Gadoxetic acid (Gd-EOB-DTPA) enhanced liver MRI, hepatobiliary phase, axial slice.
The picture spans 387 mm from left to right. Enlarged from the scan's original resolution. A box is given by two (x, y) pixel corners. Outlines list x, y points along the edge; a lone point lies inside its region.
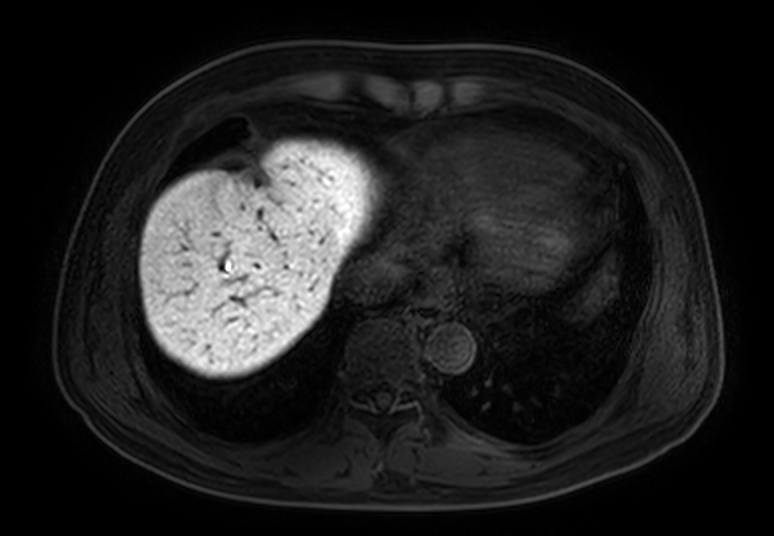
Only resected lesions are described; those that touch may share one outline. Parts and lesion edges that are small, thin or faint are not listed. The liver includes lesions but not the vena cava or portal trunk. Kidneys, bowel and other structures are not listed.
{"liver": "(140, 138)-(391, 375)"}